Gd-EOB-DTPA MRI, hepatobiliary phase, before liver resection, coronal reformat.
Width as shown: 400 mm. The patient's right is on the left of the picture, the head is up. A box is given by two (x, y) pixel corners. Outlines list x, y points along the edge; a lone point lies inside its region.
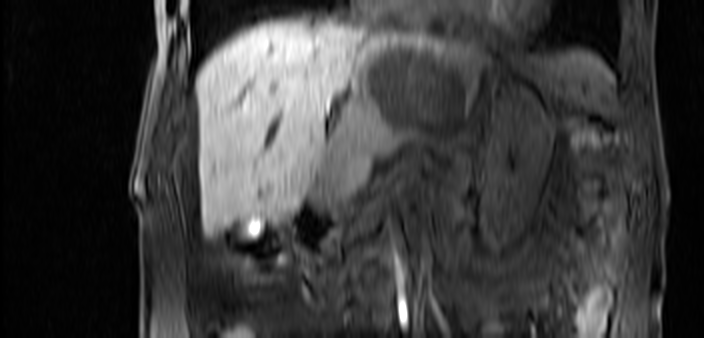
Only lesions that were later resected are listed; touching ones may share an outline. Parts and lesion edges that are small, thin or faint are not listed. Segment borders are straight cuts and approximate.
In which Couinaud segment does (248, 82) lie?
S8.
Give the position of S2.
Outline (359, 26) (372, 26) (375, 32) (398, 32) (401, 37) (438, 37) (441, 42) (464, 42) (467, 48) (479, 48) (487, 59) (487, 67) (477, 85) (477, 104) (471, 115) (344, 115) (344, 107) (354, 93).
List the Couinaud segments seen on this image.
S2, S3, S4, S5 and S8.
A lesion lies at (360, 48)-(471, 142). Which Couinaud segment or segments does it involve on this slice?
S2 with extension into S3.
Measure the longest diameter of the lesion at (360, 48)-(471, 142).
About 65 mm.
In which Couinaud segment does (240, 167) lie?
S5.
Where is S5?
Outline (200, 127) (285, 127) (285, 157) (281, 159) (277, 194) (263, 207) (258, 221) (237, 221) (212, 242) (206, 241) (202, 220).
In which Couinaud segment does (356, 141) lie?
S3.